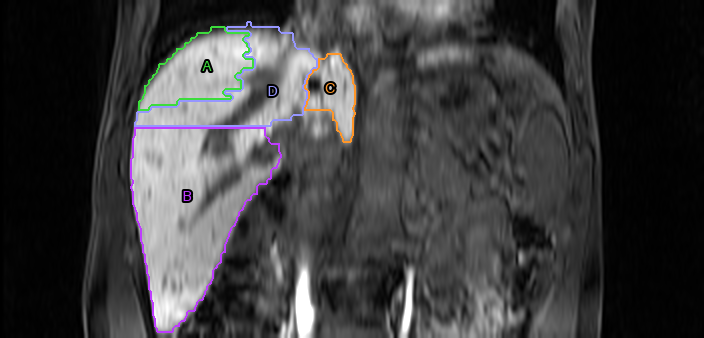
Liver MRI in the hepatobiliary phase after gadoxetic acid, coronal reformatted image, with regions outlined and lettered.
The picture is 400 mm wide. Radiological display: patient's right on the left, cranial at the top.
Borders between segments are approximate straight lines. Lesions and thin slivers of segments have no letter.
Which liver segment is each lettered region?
A: segment 7
B: segment 5
C: segment 1
D: segment 8